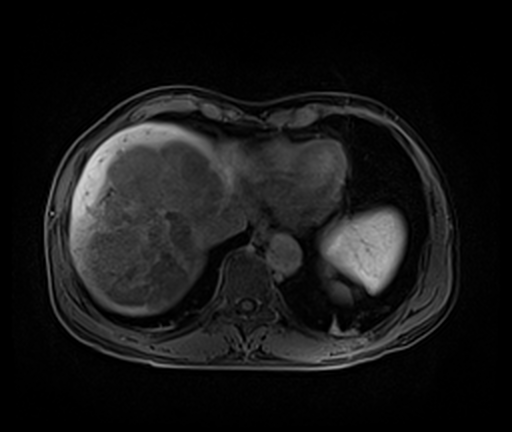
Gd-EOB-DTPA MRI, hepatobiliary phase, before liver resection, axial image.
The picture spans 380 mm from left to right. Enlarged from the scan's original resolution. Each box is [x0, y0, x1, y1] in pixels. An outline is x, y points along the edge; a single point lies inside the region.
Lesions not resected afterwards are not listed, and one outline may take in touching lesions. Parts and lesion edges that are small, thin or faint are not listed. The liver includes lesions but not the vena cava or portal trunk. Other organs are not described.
The liver lies at [70, 122, 231, 313] and [322, 206, 405, 293]. Spleen: outline 334,280 337,280 340,284 343,284 347,288 347,291 351,294 351,297 349,299 342,297 334,289 334,286 332,285 332,282. The liver lesion is seen at [84, 140, 225, 309], longest diameter 134 mm here, darker than the surrounding parenchyma.